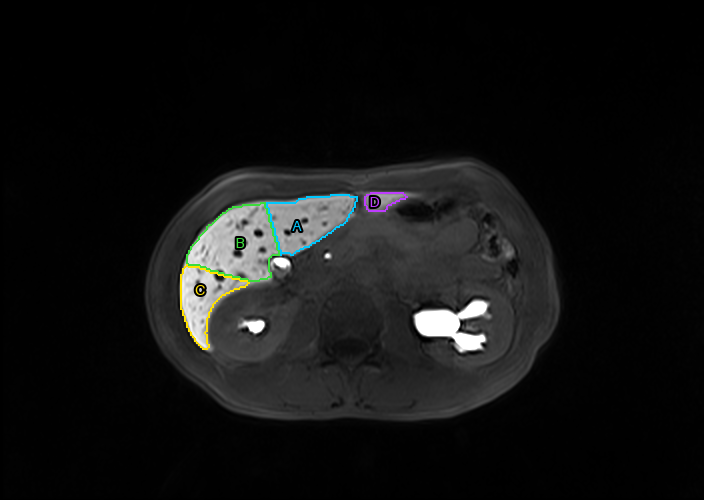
Liver MRI in the hepatobiliary phase after gadoxetic acid, transverse slice, with lettered outlines.
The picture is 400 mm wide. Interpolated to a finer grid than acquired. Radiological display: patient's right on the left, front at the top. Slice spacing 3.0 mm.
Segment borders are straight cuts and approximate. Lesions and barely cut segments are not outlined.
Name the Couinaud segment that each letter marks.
A: segment IV
B: segment V
C: segment VI
D: segment III